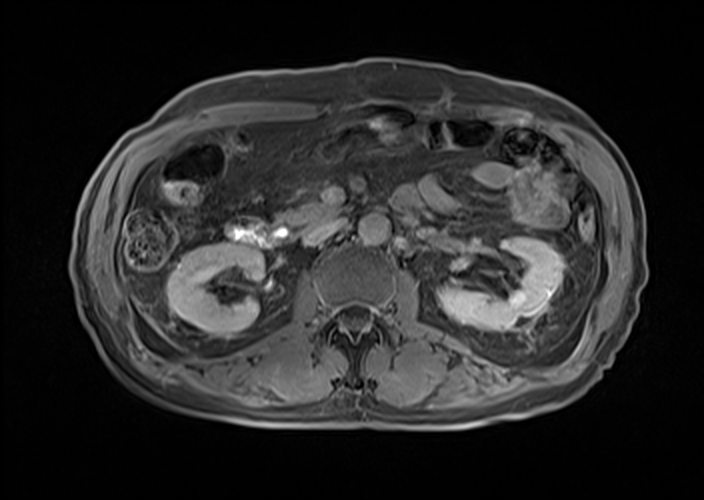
Gadoxetic acid (Gd-EOB-DTPA) enhanced liver MRI, hepatobiliary phase, axial slice.
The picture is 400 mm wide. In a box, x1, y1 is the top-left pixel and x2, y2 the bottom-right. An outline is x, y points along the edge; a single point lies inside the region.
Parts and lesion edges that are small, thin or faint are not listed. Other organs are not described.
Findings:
- Right paraspinal musculature: x1=208 y1=342 x2=349 y2=405
- Left paraspinal musculature: x1=364 y1=348 x2=507 y2=407